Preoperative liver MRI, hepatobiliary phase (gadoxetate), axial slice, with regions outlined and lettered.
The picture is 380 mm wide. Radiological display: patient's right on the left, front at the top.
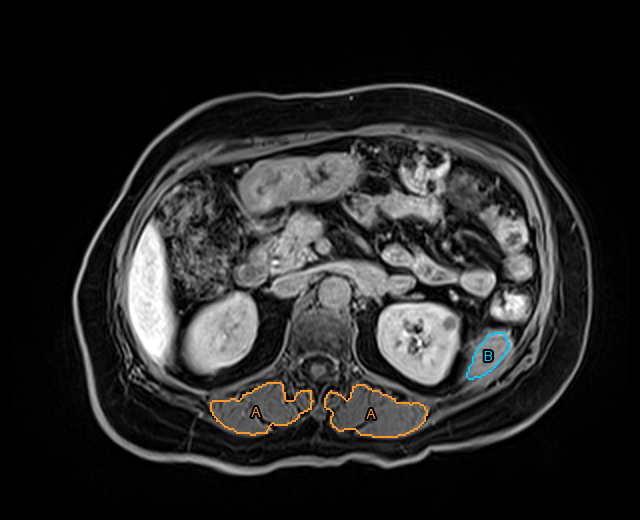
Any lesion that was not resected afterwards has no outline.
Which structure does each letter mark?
A: back muscle group (paraspinal)
B: spleen